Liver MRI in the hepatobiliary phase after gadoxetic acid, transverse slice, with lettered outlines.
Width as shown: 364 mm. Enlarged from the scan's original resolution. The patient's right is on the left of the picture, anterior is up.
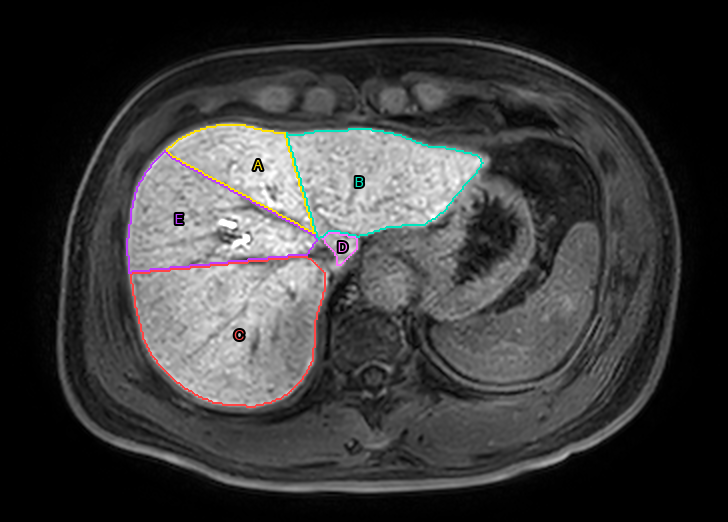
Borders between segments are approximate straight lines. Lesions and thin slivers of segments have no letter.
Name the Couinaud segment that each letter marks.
A: segment IV (left medial section)
B: segment II (left lateral section, superior)
C: segment VII (right posterior section, superior)
D: segment I (caudate lobe)
E: segment VIII (right anterior section, superior)